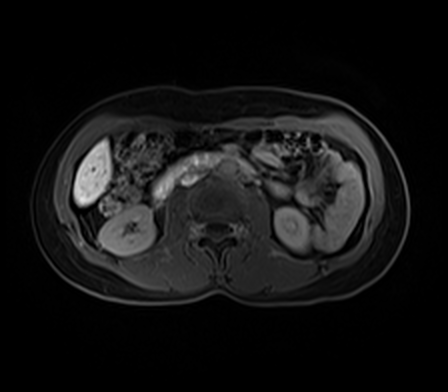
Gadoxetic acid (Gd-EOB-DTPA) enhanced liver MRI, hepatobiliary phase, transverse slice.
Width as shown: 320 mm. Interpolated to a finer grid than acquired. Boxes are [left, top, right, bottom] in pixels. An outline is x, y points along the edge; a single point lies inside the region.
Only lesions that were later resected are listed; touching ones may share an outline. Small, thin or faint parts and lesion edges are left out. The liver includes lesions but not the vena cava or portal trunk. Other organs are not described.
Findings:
- Liver: outline 100,142 107,142 109,150 109,179 103,191 93,201 78,203 74,197 78,170 84,158
- Right paraspinal musculature: outline 170,244 181,244 192,262 196,259 196,250 203,250 213,260 207,285 195,291 154,289 130,279 118,265 122,260 141,258
- Left paraspinal musculature: outline 254,244 261,244 269,248 274,256 290,262 311,264 317,271 297,285 285,289 276,289 273,285 262,287 255,293 234,289 228,275 228,254 232,250 245,250 249,256